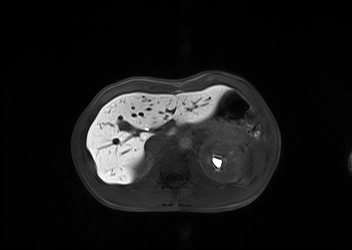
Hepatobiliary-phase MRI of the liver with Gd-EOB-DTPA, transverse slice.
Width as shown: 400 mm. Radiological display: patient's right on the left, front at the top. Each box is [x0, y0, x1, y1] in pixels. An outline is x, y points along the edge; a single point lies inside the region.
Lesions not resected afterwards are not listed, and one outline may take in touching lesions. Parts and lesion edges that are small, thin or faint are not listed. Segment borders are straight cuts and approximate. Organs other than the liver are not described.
{"segment III (left lateral section, inferior)": "[172, 84, 231, 124]", "segment IV (left medial section)": "outline 128,93 177,95 175,109 171,109 169,111 171,114 171,118 164,123 156,133 151,125 128,97", "segment V (right anterior section, inferior)": "outline 122,94 126,94 155,133 143,145 89,133 89,128 93,120 103,107", "segment VI (right posterior section, inferior)": "outline 88,134 143,146 143,155 134,167 134,179 130,183 109,183 104,181 98,175 96,162 87,147"}